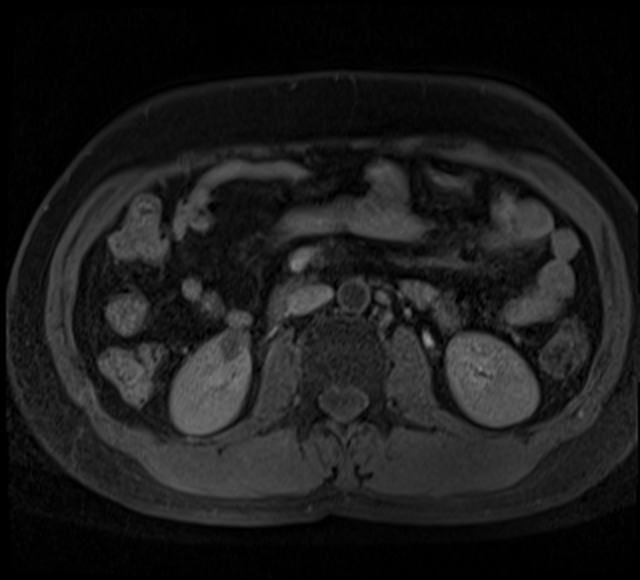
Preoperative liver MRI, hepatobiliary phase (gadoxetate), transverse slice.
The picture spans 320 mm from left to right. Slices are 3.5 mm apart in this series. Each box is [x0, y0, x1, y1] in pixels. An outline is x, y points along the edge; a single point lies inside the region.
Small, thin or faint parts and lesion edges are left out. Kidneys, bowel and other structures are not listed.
The right back muscle group (paraspinal) occupies [160, 430, 337, 499]. Left back muscle group (paraspinal): [354, 430, 535, 499].